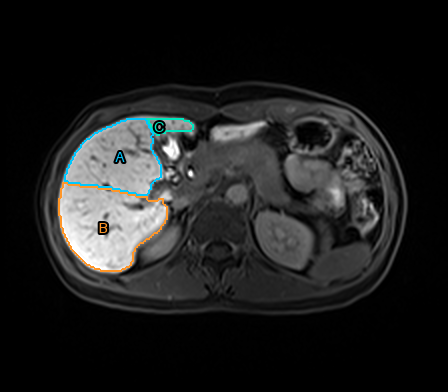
Liver MRI in the hepatobiliary phase after gadoxetic acid, transverse slice, with regions outlined and lettered.
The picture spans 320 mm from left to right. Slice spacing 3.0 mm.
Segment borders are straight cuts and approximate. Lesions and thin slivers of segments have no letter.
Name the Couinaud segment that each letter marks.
A: Couinaud segment V
B: Couinaud segment VI
C: Couinaud segment IV